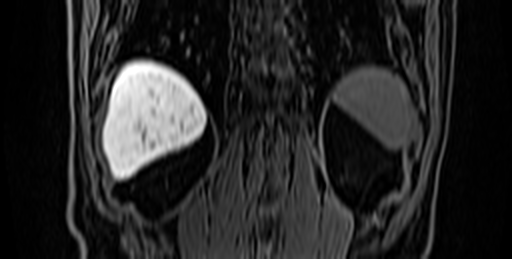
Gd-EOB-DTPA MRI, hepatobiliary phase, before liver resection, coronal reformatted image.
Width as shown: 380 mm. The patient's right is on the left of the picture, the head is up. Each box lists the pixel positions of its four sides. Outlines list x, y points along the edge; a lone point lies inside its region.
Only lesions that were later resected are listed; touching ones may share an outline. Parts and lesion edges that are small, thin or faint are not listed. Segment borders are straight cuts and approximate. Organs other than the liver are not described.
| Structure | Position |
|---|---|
| S6 | outline (108, 113) (202, 113) (205, 128) (198, 137) (188, 141) (184, 149) (166, 149) (160, 157) (145, 161) (132, 177) (111, 177) (110, 167) (104, 164) (106, 154) (100, 148) (100, 142) (104, 140) (104, 118) |
| S7 | outline (134, 57) (153, 57) (159, 65) (175, 69) (183, 81) (188, 81) (193, 86) (195, 95) (203, 98) (207, 112) (108, 112) (108, 98) (112, 95) (120, 69) (132, 65) |
No resected lesion lies on this slice.